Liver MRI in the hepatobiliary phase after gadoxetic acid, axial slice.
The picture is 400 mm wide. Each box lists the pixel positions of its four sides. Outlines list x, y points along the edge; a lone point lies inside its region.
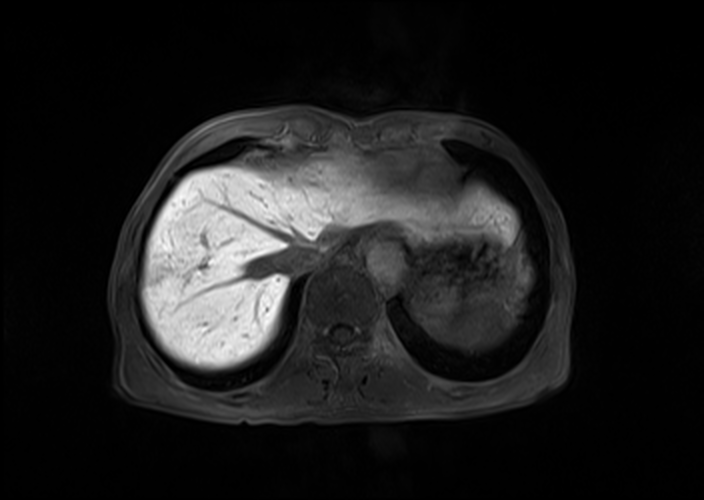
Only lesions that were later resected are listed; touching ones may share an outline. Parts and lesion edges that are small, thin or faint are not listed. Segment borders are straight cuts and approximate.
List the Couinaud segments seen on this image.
Segments 2, 4, 7 and 8.
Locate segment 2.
left=314, top=180, right=519, bottom=245.
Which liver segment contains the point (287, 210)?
Segment 4.